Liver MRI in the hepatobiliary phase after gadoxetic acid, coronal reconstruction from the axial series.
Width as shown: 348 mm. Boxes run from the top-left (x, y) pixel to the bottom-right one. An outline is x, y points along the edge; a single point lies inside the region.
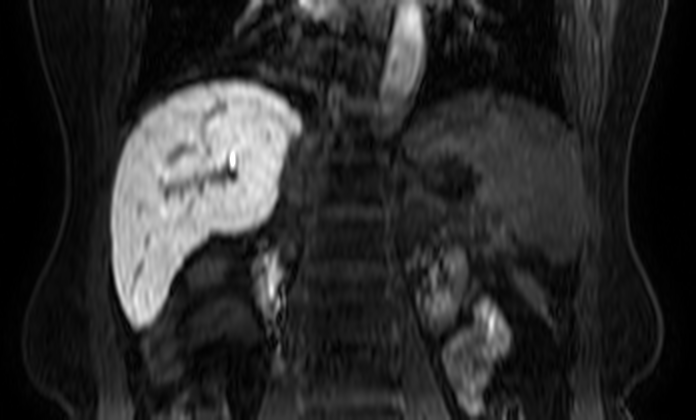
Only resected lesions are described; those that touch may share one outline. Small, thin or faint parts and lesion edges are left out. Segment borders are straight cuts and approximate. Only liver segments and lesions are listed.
{"S6": "outline 122,160 281,160 271,210 258,223 240,231 209,231 183,257 161,306 142,327 137,327 126,314 112,258 112,197", "S7": "outline 217,80 258,84 287,105 297,126 281,159 122,159 132,133 153,108 166,104 185,88 214,84"}